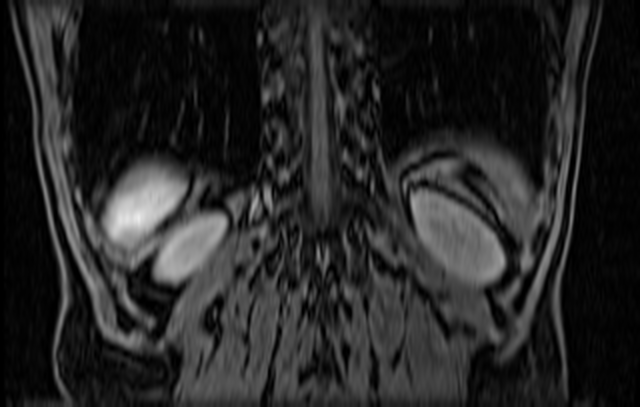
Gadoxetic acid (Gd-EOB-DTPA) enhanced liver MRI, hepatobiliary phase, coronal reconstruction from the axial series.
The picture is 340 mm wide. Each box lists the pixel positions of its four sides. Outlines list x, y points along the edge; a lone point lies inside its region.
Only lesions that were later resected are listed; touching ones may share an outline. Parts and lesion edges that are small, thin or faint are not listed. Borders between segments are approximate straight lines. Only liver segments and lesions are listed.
Segment VI lies at (137, 206).
No lesion that was later resected is cut by this slice.